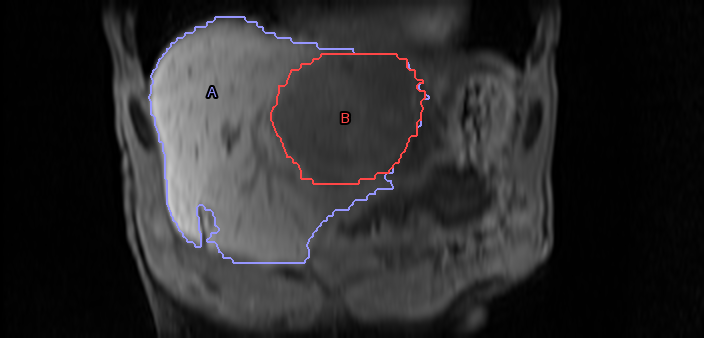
Gd-EOB-DTPA MRI, hepatobiliary phase, before liver resection, coronal reconstruction from the axial series, with regions outlined and lettered.
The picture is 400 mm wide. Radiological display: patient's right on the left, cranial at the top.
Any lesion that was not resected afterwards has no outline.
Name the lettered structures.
A: liver
B: focal liver lesion (later resected)